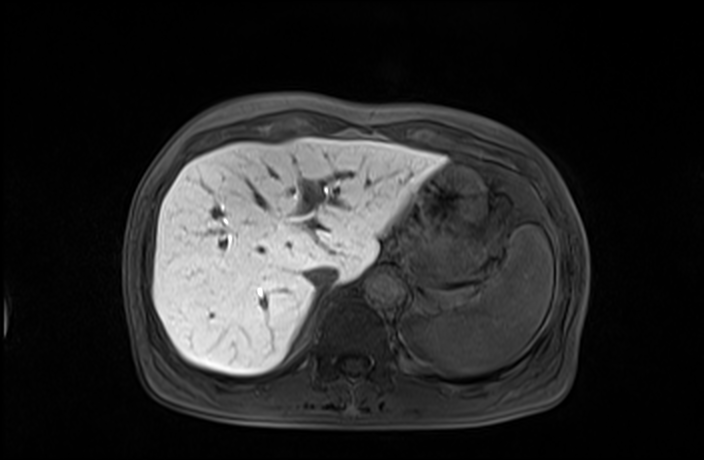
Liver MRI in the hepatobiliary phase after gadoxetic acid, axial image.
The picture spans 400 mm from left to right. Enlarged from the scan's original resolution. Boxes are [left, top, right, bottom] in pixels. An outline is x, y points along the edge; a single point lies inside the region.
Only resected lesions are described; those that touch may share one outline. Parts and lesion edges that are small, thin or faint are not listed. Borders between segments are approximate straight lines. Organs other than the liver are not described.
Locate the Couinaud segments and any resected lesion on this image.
Segment I (caudate lobe) lies at (351, 254). Segment II (left lateral section, superior): (362, 186). Segment IV (left medial section): (284, 175). Segment VII (right posterior section, superior) lies at (241, 326). Segment VIII (right anterior section, superior): (212, 224).
No resected lesion lies on this slice.